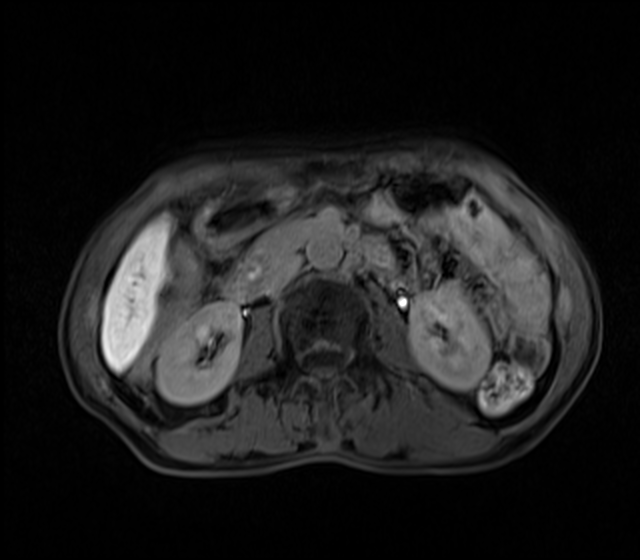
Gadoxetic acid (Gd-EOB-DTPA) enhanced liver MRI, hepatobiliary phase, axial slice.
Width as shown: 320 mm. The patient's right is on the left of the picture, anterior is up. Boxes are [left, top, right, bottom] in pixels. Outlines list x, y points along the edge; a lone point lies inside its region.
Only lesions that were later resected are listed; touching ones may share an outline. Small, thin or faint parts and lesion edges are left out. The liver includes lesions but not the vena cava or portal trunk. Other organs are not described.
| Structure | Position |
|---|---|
| liver | outline 160,212 167,212 173,223 167,240 165,275 153,294 157,307 139,353 123,371 116,371 108,363 102,345 106,300 126,252 142,228 |
| right paraspinal muscle group | outline 250,394 273,398 278,410 290,398 303,402 311,416 309,437 298,439 295,451 287,453 252,449 229,457 182,455 166,445 170,432 201,434 204,430 227,428 238,415 242,400 |
| left paraspinal muscle group | outline 402,388 430,410 483,430 489,443 461,455 423,459 416,459 409,445 383,455 358,451 342,435 346,404 366,396 387,398 |
No lesion that was later resected is cut by this slice.